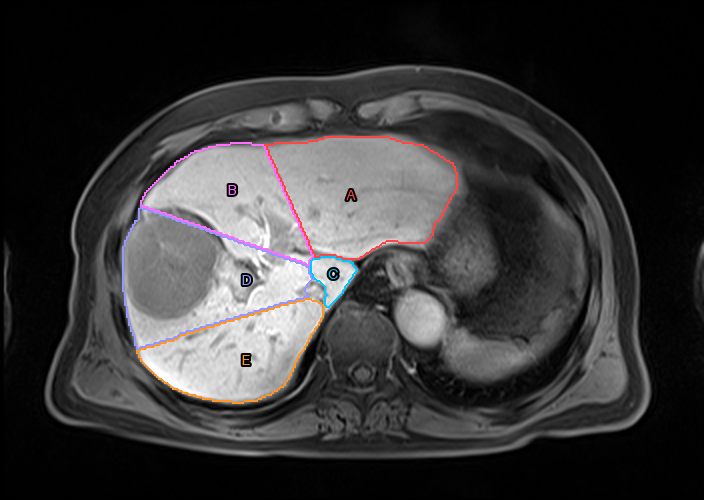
Gadoxetic acid (Gd-EOB-DTPA) enhanced liver MRI, hepatobiliary phase, axial image, with regions outlined and lettered.
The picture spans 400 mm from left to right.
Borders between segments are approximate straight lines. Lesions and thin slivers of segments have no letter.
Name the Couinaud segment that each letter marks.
A: segment II
B: segment IV
C: segment I
D: segment VIII
E: segment VII